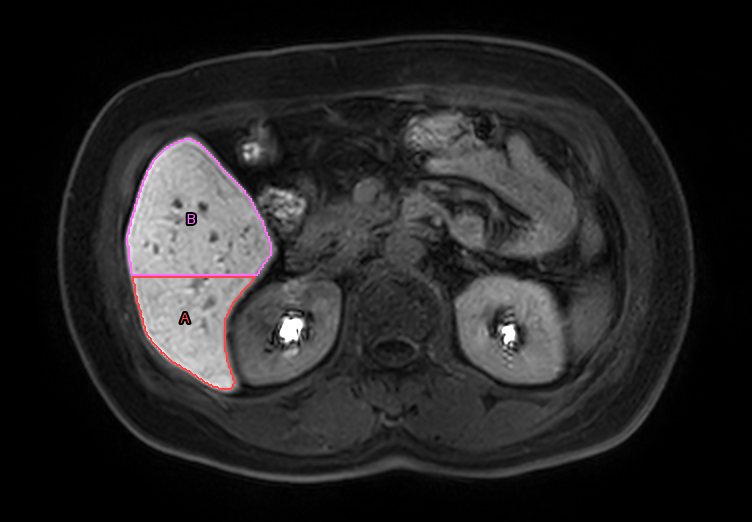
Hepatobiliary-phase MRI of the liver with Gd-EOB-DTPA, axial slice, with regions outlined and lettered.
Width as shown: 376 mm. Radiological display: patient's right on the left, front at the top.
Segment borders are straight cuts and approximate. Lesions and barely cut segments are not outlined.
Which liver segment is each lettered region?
A: segment VI (right posterior section, inferior)
B: segment V (right anterior section, inferior)